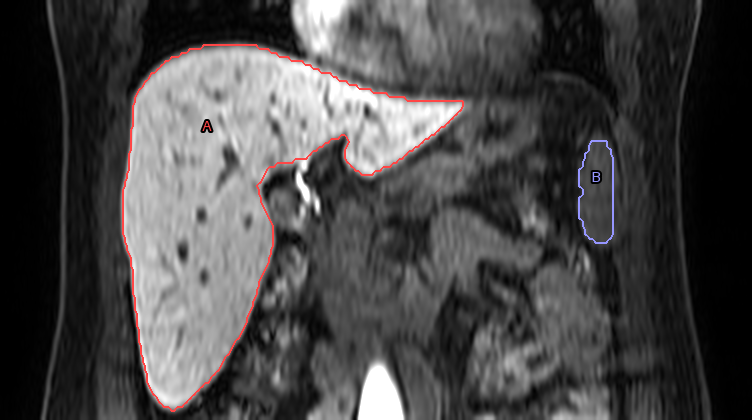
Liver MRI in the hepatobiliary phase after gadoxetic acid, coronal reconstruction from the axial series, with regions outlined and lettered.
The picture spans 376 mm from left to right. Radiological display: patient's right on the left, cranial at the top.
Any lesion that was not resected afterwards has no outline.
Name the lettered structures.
A: liver
B: spleen